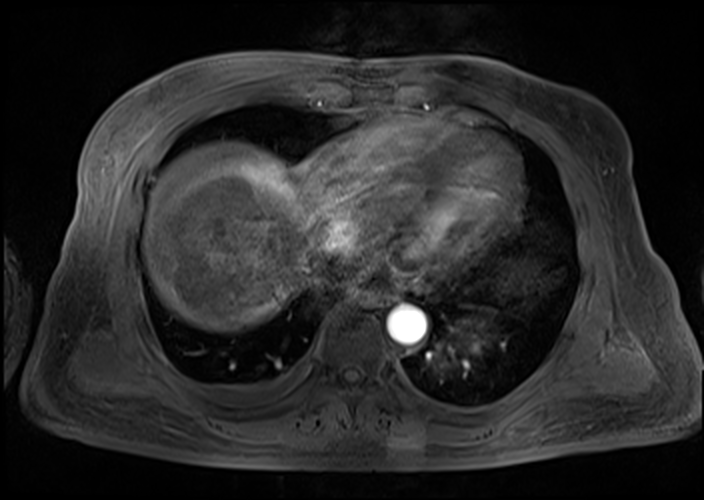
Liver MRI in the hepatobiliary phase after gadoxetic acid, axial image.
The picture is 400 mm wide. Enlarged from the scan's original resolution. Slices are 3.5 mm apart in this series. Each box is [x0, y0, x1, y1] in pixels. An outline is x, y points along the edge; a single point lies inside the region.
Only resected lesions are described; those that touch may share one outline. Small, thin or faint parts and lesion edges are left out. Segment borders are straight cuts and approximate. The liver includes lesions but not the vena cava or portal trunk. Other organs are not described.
Findings:
- Liver: [144, 142, 307, 333]
- Hepatic lesion: [148, 172, 299, 321]; located in segment VII; measuring 87 mm on this slice